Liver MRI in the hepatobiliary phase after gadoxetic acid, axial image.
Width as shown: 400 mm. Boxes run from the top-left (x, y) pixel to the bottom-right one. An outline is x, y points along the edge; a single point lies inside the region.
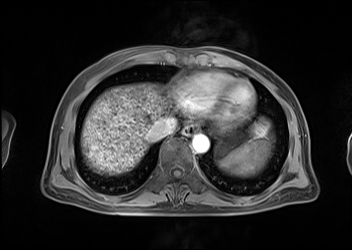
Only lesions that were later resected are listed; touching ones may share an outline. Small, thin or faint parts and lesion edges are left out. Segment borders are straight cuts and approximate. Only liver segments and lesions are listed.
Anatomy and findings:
- Segment II: outline 162,91 169,95 174,101 175,103 175,117 174,116 164,116 161,118
- Segment IV: outline 131,85 149,85 150,87 157,87 160,89 161,105 159,121 149,125 148,123 147,124 147,122 142,122 96,99 111,90
- Segment VII: outline 142,141 148,144 147,150 140,161 131,170 125,173 101,173 88,165 85,160 99,156 103,153 140,143
- Segment VIII: outline 96,100 150,126 143,137 143,140 84,159 81,153 82,128 85,119
No lesion that was later resected is cut by this slice.